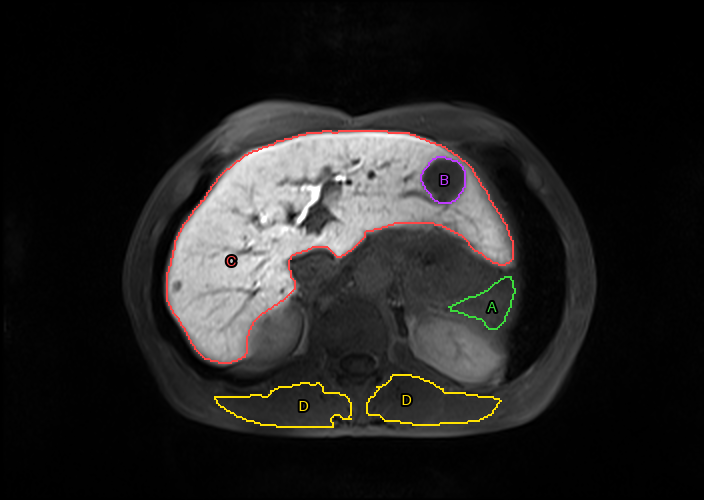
Liver MRI in the hepatobiliary phase after gadoxetic acid, axial image, with lettered outlines.
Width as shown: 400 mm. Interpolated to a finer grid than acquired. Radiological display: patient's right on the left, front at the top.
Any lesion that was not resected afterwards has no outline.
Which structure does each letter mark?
A: spleen
B: focal liver lesion (later resected)
C: liver
D: paraspinal muscle group